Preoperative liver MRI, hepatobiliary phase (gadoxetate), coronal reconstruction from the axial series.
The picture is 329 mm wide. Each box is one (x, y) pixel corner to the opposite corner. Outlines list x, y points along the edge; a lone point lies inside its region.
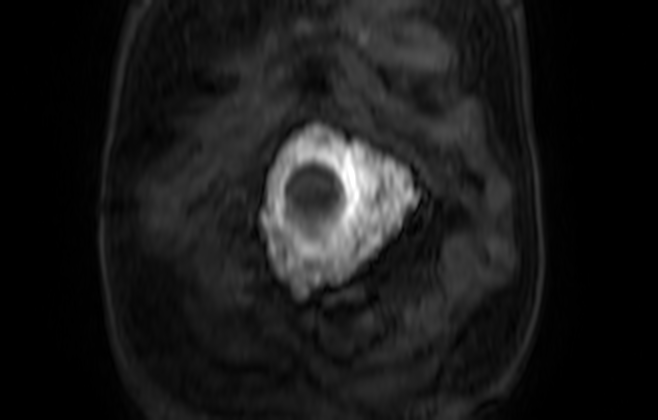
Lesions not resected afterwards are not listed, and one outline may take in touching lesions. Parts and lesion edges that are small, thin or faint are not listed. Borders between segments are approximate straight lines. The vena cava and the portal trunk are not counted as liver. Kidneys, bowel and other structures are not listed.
Liver: outline 311,128 330,128 361,148 404,160 399,170 411,174 403,178 429,198 405,217 408,231 379,241 381,250 351,273 352,283 321,283 301,295 290,283 274,282 288,277 276,274 270,258 276,253 258,233 264,230 260,217 270,182 262,169 284,154 297,132. The spleen is seen at outline 453,240 457,244 466,244 472,248 473,258 479,262 465,267 462,271 447,271 444,267 439,267 439,264 446,262 442,258 442,253. Lesion: outline 303,160 328,164 347,193 343,205 347,214 338,223 295,223 286,218 290,209 284,206 284,181 288,169 296,168 and outline 291,228 332,228 333,230 330,235 325,235 322,239 303,239 296,231 291,231, located in S3, partly also S2, 37 mm across on this slice (largest piece), darker than the surrounding parenchyma.